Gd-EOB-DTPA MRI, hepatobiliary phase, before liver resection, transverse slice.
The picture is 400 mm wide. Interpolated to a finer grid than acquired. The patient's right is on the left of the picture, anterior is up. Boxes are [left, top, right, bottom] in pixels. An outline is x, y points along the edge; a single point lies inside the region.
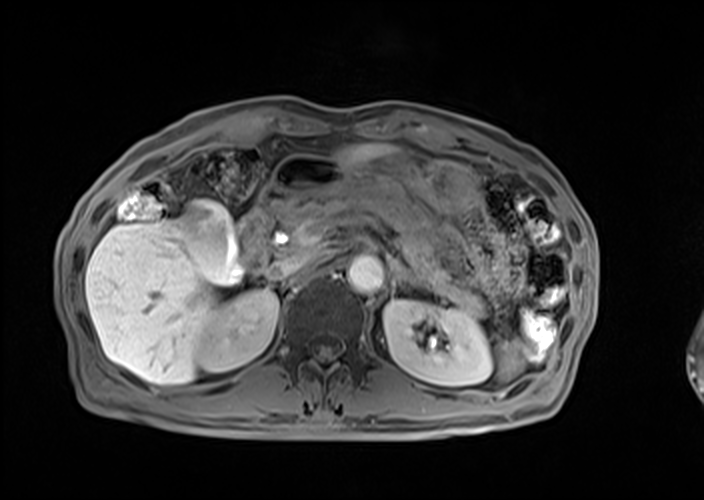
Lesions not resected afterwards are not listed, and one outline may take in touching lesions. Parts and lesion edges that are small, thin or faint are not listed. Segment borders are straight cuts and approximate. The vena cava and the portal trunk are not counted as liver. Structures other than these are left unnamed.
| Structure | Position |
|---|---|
| liver | outline 134,224 163,228 215,300 193,340 195,379 183,385 150,383 121,363 112,361 102,349 100,336 90,319 86,299 86,268 90,258 114,226 and point (357, 156) |
| spleen | outline 506,350 509,350 510,354 515,354 515,357 517,358 517,369 515,371 510,371 509,373 500,373 500,370 498,369 500,354 505,354 |
| right back muscle group (paraspinal) | (268, 393) |
| left back muscle group (paraspinal) | outline 370,374 383,374 408,390 415,390 416,394 455,402 461,409 441,417 419,419 346,417 344,408 332,399 334,388 340,382 355,382 360,390 365,390 |
No resected lesion lies on this slice.